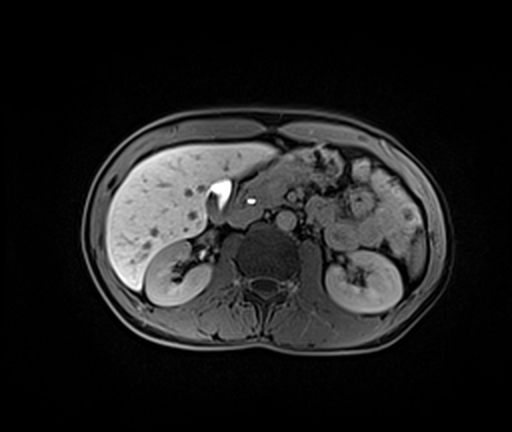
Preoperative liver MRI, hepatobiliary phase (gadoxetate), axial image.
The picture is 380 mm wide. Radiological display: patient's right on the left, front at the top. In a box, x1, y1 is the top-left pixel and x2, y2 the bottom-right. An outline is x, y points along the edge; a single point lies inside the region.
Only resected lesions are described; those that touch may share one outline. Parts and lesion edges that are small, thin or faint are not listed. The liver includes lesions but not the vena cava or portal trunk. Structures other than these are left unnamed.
{"liver": "outline 218,144 261,144 267,146 271,153 241,173 214,177 205,188 207,195 203,229 191,237 172,241 162,247 149,260 143,272 141,287 132,289 116,273 106,243 108,214 118,188 140,162 164,150", "spleen": "outline 418,238 423,238 425,242 425,265 417,275 414,275 410,271 410,266 412,265 412,254 414,253 414,242", "right paraspinal muscle group": "outline 228,298 231,298 230,310 239,308 255,314 255,337 245,341 224,341 221,335 190,335 168,325 162,319 164,312 207,314", "left paraspinal muscle group": "outline 308,308 323,310 328,316 377,318 379,325 367,337 349,345 328,347 278,343 270,331 274,318 282,312 305,314"}
No resected lesion lies on this slice.